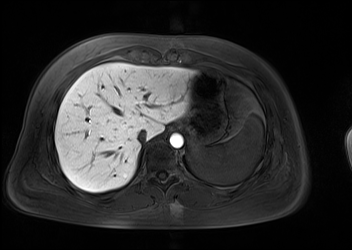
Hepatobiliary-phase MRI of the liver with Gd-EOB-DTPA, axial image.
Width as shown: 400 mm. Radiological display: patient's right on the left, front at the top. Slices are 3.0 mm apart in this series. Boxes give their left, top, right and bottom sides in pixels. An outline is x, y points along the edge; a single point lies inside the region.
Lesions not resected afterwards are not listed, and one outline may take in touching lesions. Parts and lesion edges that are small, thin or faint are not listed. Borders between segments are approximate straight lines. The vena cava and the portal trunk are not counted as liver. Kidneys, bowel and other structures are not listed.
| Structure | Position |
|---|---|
| liver | left=55, top=62, right=195, bottom=191 |
| spleen | outline (251, 117) (258, 121) (262, 134) (260, 135) (258, 156) (247, 172) (238, 179) (227, 181) (212, 179) (190, 166) (189, 161) (195, 155) (200, 155) (209, 149) (220, 146) (229, 147) |